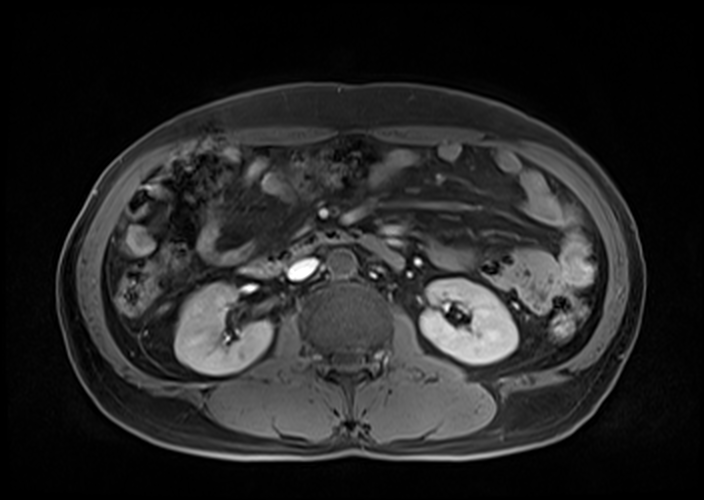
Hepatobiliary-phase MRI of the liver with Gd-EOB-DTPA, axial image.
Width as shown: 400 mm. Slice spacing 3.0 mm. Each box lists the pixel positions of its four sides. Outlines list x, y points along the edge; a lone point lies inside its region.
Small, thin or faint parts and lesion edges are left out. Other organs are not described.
The right paraspinal musculature occupies left=212, top=374, right=345, bottom=441. The left paraspinal musculature lies at left=360, top=370, right=495, bottom=441.